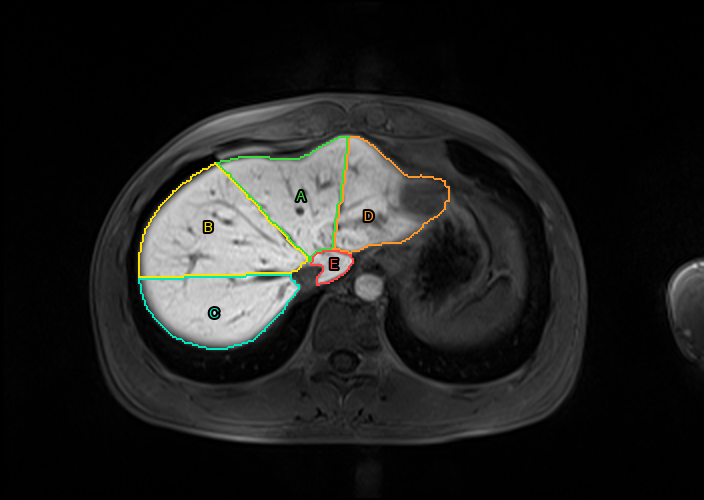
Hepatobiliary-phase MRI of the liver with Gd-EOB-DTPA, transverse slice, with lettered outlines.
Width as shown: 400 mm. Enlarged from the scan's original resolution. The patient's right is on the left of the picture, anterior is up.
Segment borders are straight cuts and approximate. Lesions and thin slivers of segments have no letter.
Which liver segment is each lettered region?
A: segment IV
B: segment VIII
C: segment VII
D: segment II
E: segment I